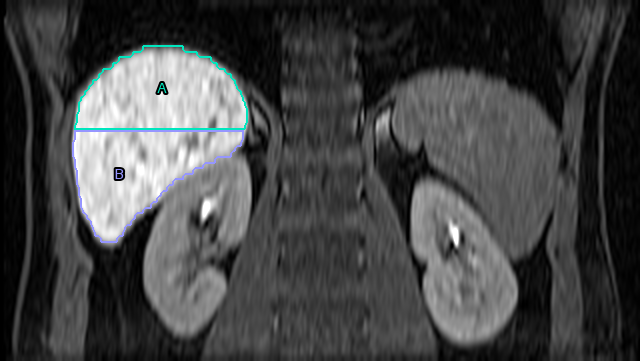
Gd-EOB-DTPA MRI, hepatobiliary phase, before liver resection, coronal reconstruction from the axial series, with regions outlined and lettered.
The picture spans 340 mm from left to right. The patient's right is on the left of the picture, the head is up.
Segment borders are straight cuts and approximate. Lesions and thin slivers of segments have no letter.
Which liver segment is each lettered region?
A: segment VII (right posterior section, superior)
B: segment VI (right posterior section, inferior)